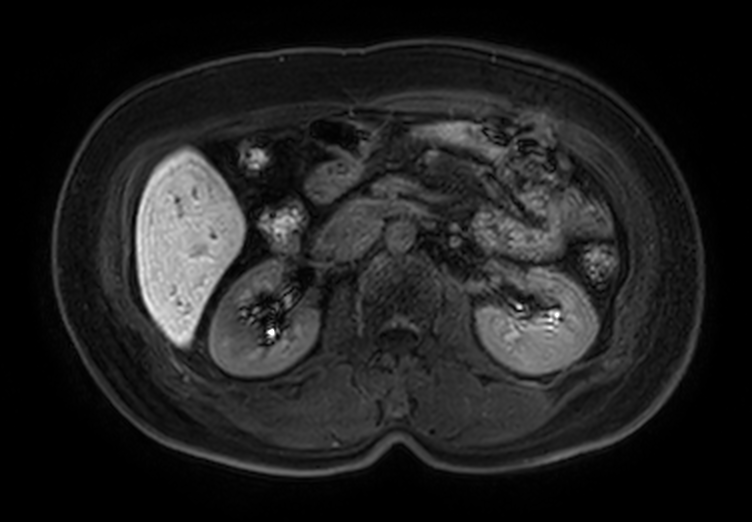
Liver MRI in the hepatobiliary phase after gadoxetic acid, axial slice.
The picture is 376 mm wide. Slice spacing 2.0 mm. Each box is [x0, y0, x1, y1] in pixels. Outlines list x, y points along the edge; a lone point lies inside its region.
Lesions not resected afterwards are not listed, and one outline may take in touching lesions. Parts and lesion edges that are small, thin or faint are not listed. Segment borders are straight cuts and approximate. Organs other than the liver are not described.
Segment V is seen at (189, 228). Segment VI lies at (176, 308).
This slice passes through no resected lesion.